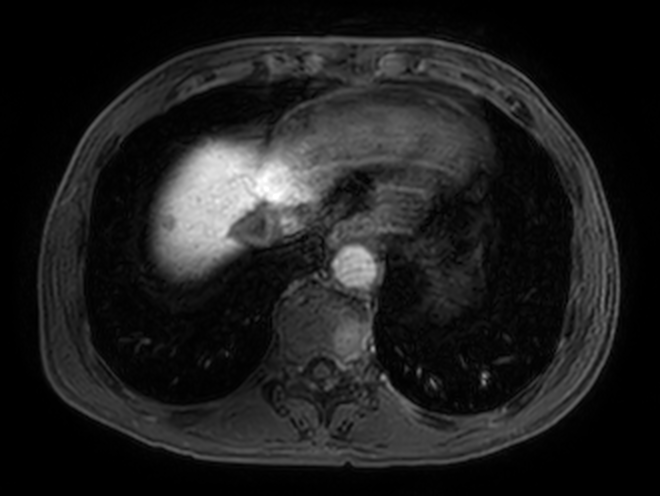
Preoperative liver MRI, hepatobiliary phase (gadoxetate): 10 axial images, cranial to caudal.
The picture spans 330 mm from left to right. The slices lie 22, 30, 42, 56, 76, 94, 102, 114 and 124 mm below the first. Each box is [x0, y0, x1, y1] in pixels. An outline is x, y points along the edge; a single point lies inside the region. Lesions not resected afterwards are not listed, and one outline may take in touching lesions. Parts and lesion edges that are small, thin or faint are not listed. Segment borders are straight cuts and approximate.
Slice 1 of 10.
Cuts S2, S4, S7 and S8. Hepatic lesion 3 at [164, 216, 177, 229], lying in S8, 7 mm across on this slice, darker than the surrounding parenchyma.
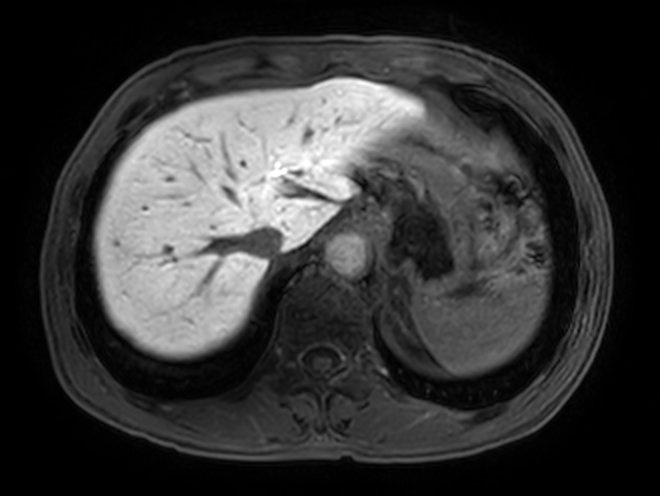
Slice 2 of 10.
Cuts S1, S2, S4, S7 and S8.
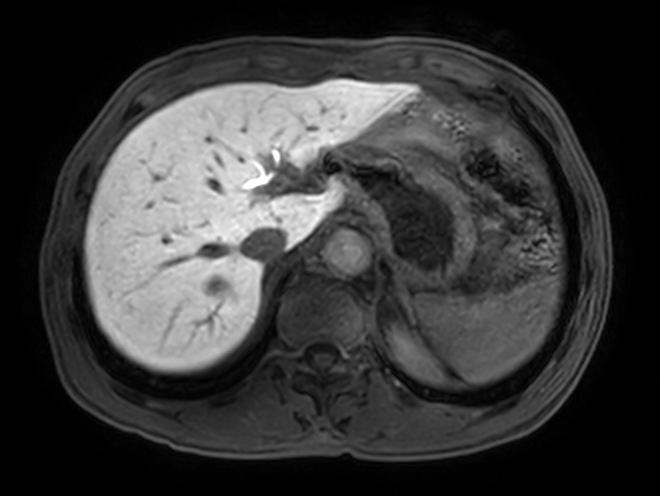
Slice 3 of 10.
Cuts S1, S2, S4, S7 and S8. Hepatic lesion 1 at [202, 276, 229, 293], located in S7, longest diameter 14 mm here, hypointense to the surrounding liver.
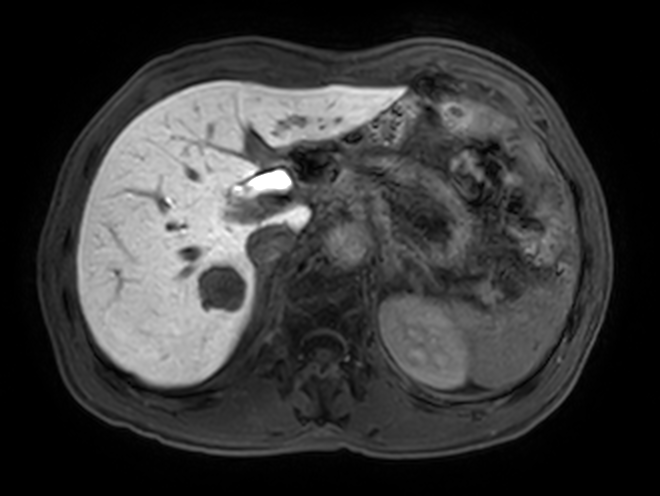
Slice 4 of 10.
Cuts S1, S3, S4, S7 and S8. Hepatic lesion 1 at [198, 264, 247, 311], located in S7, measuring 28 mm on this slice, darker than the surrounding parenchyma.
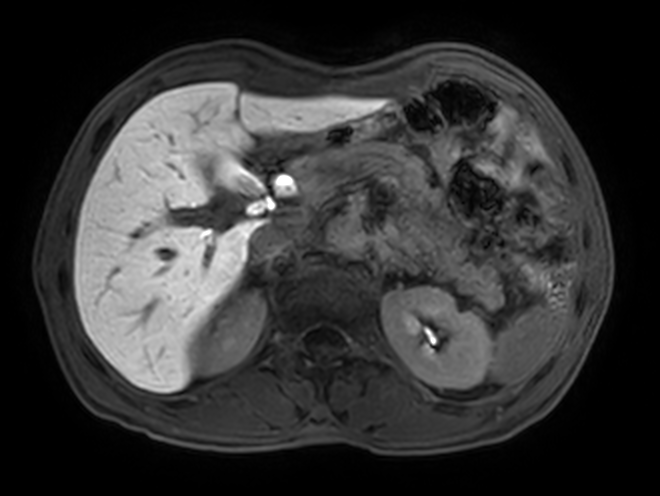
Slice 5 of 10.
Cuts S3, S4, S5 and S6.
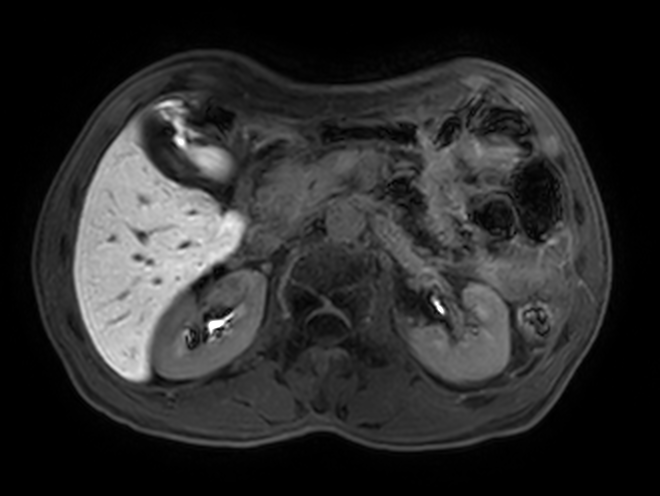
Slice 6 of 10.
Cuts S5 and S6.
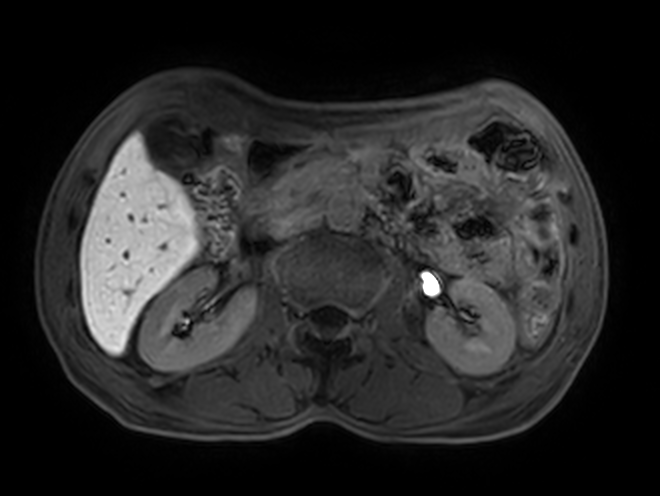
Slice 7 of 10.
Cuts S5 and S6.
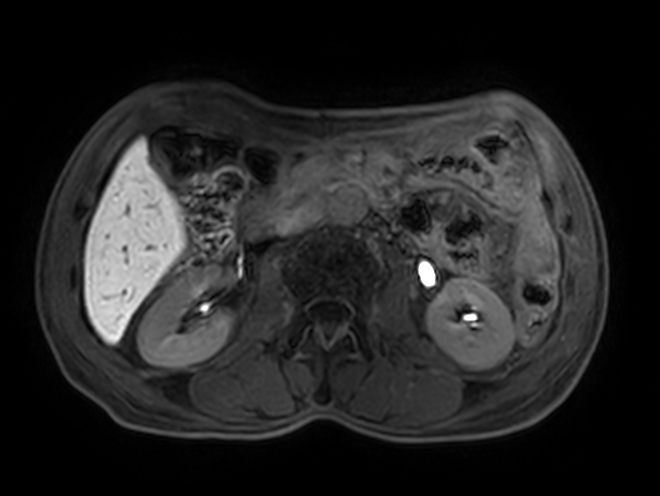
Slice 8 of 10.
Cuts S5 and S6.
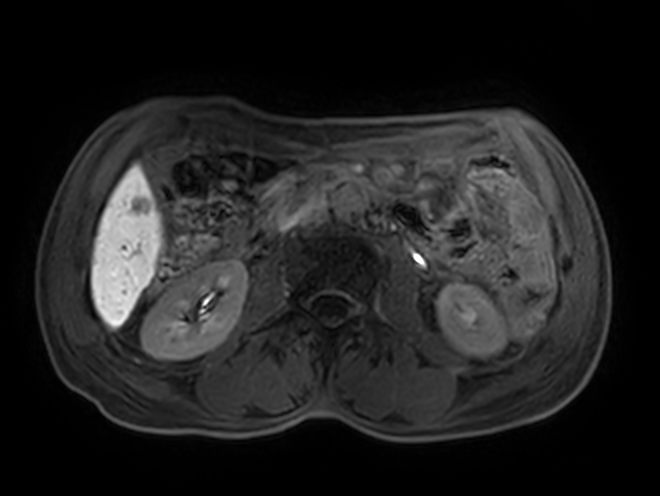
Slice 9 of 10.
Cuts the liver. Hepatic lesion 2 at [132, 196, 151, 213], 11 mm across on this slice, darker than the surrounding parenchyma.
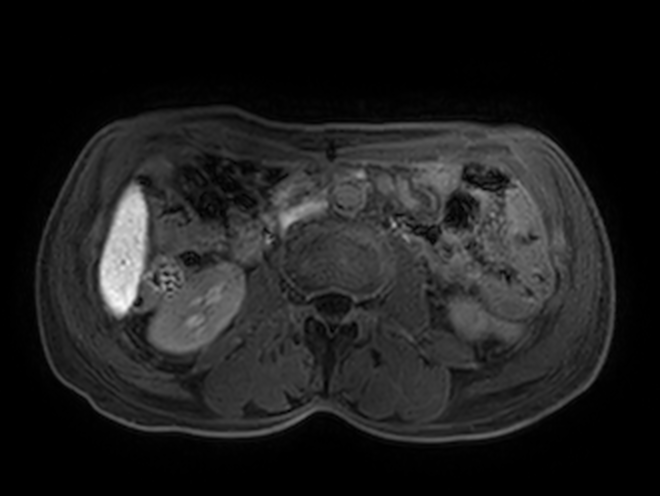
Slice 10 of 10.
Cuts the liver.
Summary: hepatic lesion 1 in S7, up to 28 mm across; hepatic lesion 2, up to 11 mm across; hepatic lesion 3 in S8, up to 7 mm across; later resected.